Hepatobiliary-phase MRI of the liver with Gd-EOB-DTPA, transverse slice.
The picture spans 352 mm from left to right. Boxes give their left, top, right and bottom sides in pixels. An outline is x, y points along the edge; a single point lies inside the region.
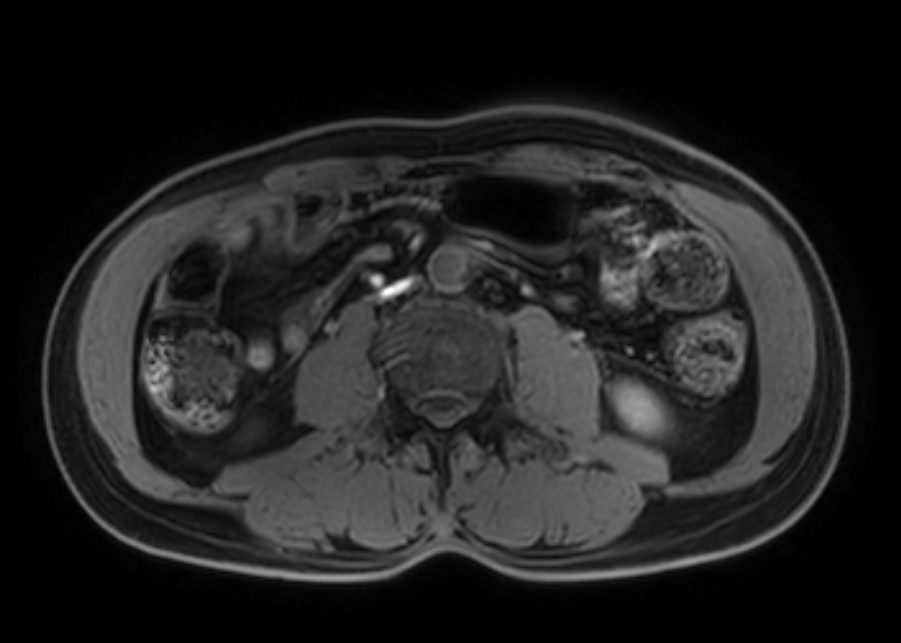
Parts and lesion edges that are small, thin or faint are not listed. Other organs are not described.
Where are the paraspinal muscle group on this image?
The right paraspinal muscle group occupies outline (332, 458) (431, 480) (427, 504) (416, 505) (415, 535) (377, 548) (348, 532) (326, 532) (333, 549) (324, 549) (315, 539) (313, 548) (302, 547) (248, 525) (258, 490). The left paraspinal muscle group occupies outline (495, 458) (505, 471) (514, 463) (533, 460) (564, 473) (597, 470) (637, 483) (644, 502) (636, 518) (609, 539) (550, 540) (541, 533) (530, 545) (493, 541) (478, 533) (471, 521) (468, 496) (472, 483).